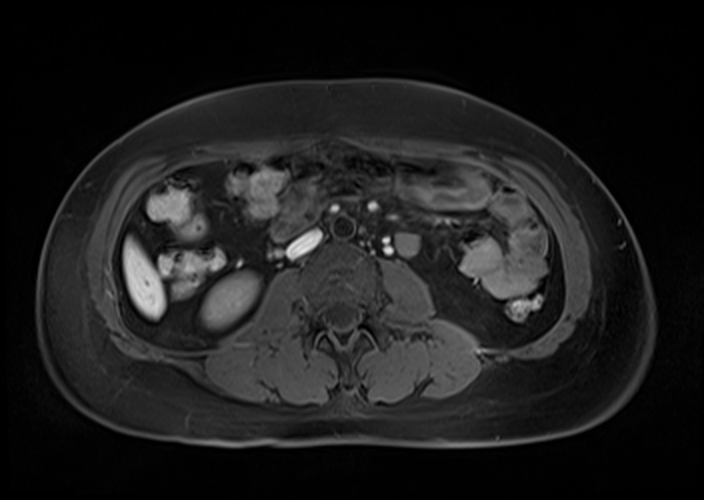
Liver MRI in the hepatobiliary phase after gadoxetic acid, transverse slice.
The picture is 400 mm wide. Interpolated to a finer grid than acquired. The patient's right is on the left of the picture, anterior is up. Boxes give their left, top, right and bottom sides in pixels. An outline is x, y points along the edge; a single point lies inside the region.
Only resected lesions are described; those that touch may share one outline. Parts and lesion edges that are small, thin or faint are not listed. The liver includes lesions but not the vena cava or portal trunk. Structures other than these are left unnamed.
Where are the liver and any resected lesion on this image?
The liver occupies outline (126, 238) (135, 240) (137, 247) (141, 250) (141, 253) (145, 256) (161, 282) (163, 309) (159, 315) (146, 313) (136, 303) (132, 292) (128, 289) (126, 272) (124, 271).
This slice passes through no resected lesion.